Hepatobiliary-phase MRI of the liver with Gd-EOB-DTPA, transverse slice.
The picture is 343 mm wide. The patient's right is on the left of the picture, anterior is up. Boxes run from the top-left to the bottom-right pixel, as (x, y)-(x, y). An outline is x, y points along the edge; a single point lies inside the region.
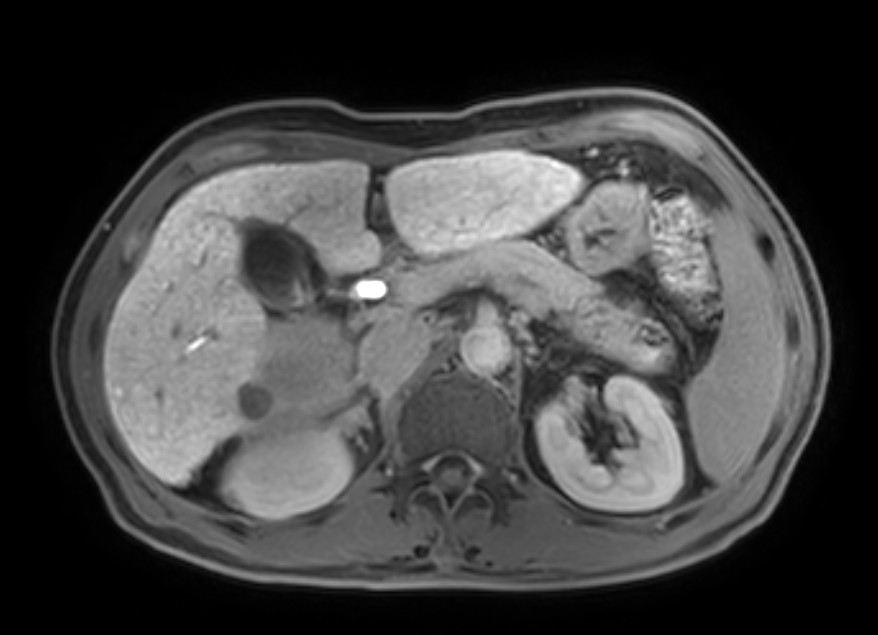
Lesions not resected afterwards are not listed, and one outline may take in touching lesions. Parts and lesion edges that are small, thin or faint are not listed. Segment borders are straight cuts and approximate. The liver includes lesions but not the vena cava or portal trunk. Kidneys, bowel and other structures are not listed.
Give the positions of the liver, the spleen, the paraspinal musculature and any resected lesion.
The liver occupies outline (261, 159) (338, 159) (368, 169) (363, 213) (380, 247) (368, 270) (338, 277) (296, 232) (259, 218) (241, 217) (237, 248) (263, 323) (273, 326) (296, 314) (331, 318) (353, 337) (358, 370) (332, 411) (308, 423) (236, 433) (215, 448) (189, 485) (170, 484) (131, 453) (113, 420) (102, 366) (105, 331) (150, 235) (185, 190) (213, 173) and outline (478, 151) (546, 156) (577, 174) (579, 193) (521, 232) (476, 239) (441, 252) (410, 247) (396, 231) (389, 211) (387, 172). Spleen: outline (724, 221) (750, 252) (773, 310) (779, 385) (754, 445) (731, 474) (718, 477) (705, 472) (697, 457) (689, 430) (689, 392) (728, 329) (732, 307) (716, 255) (716, 229). The right paraspinal musculature lies at outline (378, 493) (395, 495) (392, 514) (397, 519) (413, 503) (432, 510) (436, 530) (429, 540) (391, 558) (338, 560) (273, 556) (261, 545) (269, 534) (302, 524) (323, 523) (350, 507) (356, 498). The left paraspinal musculature lies at (538, 535). The focal liver lesion is seen at outline (315, 317) (337, 322) (353, 337) (357, 351) (357, 373) (336, 407) (308, 423) (260, 423) (245, 417) (237, 397) (265, 337) (285, 322), lying in Couinaud segment VI with extension into Couinaud segment V, 53 mm across on this slice, darker than the surrounding parenchyma.